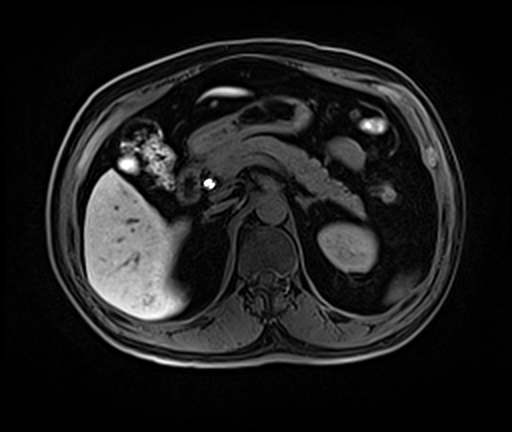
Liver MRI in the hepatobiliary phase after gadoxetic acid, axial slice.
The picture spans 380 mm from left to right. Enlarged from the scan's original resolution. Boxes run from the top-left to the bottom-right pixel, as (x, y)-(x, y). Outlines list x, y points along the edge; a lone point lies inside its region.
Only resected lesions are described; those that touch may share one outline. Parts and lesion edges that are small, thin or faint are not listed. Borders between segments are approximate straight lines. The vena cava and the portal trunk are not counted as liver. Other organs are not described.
On this slice:
- Liver: box (84, 168)-(189, 317) and outline (218, 86) (233, 86) (234, 88) (245, 88) (247, 90) (247, 93) (245, 95) (210, 95) (209, 97) (206, 97) (203, 101) (200, 101) (198, 99) (204, 92) (207, 92) (208, 90) (211, 90) (212, 88) (217, 88)
- Spleen: outline (402, 276) (409, 276) (413, 280) (413, 285) (397, 301) (394, 301) (393, 303) (388, 303) (384, 299) (384, 296) (390, 291) (390, 288)
- Right paraspinal muscle group: outline (238, 302) (241, 302) (243, 311) (261, 326) (261, 333) (253, 341) (239, 347) (217, 351) (188, 349) (176, 343) (176, 334) (198, 328) (211, 328) (218, 314)
- Left paraspinal muscle group: outline (298, 298) (313, 302) (317, 313) (330, 326) (357, 324) (367, 328) (367, 333) (359, 339) (341, 343) (314, 343) (292, 333) (284, 323) (284, 318) (290, 310) (296, 314) (300, 311)
This slice passes through no resected lesion.